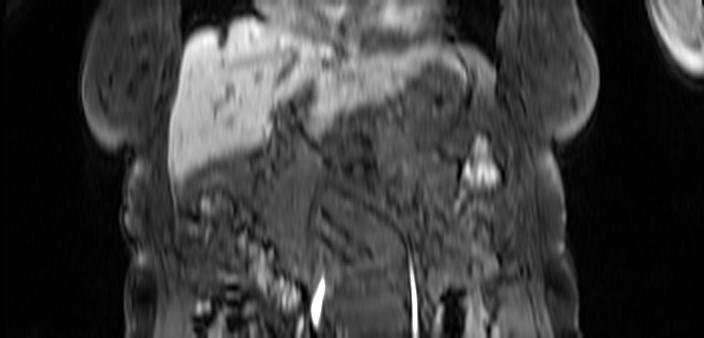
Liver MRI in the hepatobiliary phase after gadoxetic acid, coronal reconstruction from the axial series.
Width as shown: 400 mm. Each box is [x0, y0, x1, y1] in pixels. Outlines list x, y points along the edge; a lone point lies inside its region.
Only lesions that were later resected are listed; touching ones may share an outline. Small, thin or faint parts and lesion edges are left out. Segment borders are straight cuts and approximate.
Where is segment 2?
Outline 328,53 337,58 347,53 356,53 359,58 450,53 465,72 462,77 442,57 435,57 414,73 407,73 399,88 384,99 363,99 360,105 321,105 320,90 330,77.
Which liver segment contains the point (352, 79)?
Segment 2.
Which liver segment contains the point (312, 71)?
Segment 4.
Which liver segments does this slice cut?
Segments 1, 2, 3, 4, 5 and 8.
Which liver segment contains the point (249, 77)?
Segment 8.